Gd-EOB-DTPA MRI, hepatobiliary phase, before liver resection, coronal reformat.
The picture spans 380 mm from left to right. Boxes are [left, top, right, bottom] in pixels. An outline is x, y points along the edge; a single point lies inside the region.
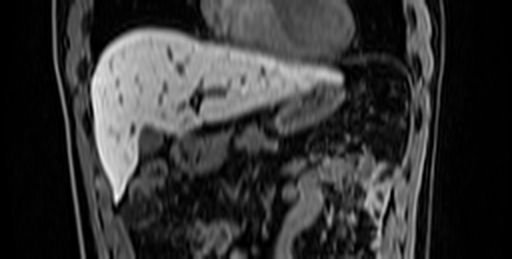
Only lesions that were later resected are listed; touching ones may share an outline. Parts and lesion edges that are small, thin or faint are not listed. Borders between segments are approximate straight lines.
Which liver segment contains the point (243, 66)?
S2.
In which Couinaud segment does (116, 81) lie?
S8.
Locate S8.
Outline 127,32 135,33 137,71 143,104 93,105 92,78 98,61 104,49 113,40 125,36.
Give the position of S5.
[94, 105, 145, 201].
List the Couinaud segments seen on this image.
S2, S3, S4, S5 and S8.